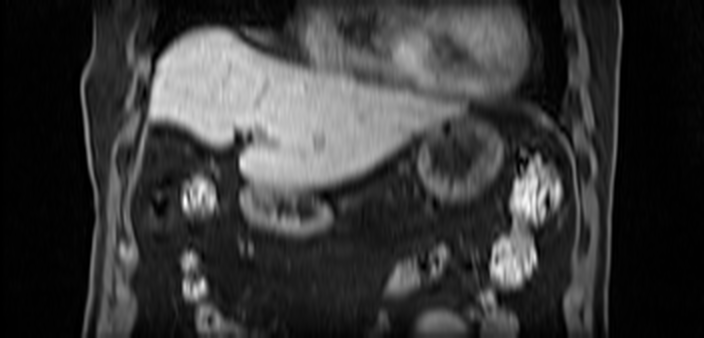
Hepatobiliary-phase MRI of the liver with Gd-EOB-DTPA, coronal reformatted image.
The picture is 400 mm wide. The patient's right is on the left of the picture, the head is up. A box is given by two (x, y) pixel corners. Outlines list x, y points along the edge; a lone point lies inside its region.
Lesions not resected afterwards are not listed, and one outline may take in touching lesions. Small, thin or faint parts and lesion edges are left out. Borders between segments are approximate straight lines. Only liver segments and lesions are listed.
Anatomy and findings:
- Segment II: (337, 102)
- Segment III: (283, 158)
- Segment IV: (209, 83)
This slice passes through no resected lesion.